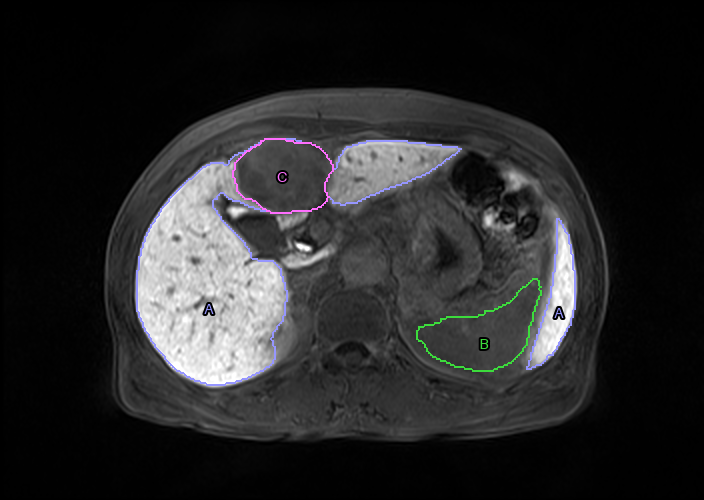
Gadoxetic acid (Gd-EOB-DTPA) enhanced liver MRI, hepatobiliary phase, axial image, with lettered outlines.
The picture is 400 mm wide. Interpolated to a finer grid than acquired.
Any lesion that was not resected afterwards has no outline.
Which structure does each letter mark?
A: liver
B: spleen
C: lesion (later resected)